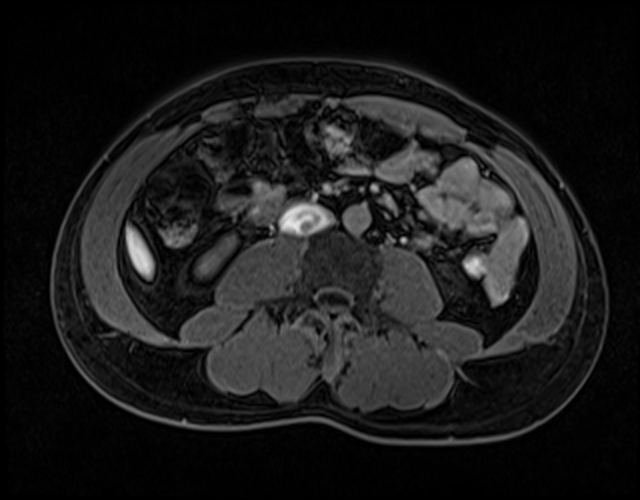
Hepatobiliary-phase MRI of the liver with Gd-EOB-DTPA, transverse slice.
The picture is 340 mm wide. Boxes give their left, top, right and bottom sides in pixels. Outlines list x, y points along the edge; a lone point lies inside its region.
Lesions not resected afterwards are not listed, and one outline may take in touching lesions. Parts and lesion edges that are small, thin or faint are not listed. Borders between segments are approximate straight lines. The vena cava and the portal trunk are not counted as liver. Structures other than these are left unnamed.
{"liver": "outline (128, 230) (137, 234) (137, 237) (141, 240) (141, 243) (151, 260) (151, 271) (147, 275) (142, 273) (136, 267) (136, 264) (132, 259) (130, 246) (128, 245)"}